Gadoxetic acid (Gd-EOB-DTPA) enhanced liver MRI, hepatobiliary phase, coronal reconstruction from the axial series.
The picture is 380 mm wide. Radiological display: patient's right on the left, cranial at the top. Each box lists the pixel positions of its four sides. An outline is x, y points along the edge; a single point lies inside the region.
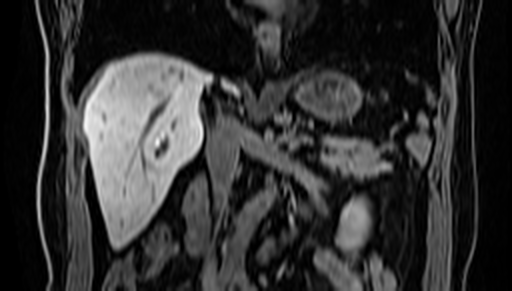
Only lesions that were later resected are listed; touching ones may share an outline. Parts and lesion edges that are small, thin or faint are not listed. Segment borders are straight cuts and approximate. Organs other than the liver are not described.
Findings:
- Segment 6: outline (87, 109) (197, 109) (199, 114) (201, 144) (197, 152) (175, 170) (149, 221) (124, 246) (113, 246) (106, 229) (90, 160) (90, 142) (84, 128) (84, 114)
- Segment 7: outline (136, 53) (165, 53) (167, 57) (179, 57) (187, 65) (193, 65) (195, 69) (207, 73) (209, 79) (199, 94) (197, 108) (88, 108) (88, 102) (106, 65) (110, 65) (112, 61) (120, 61) (122, 57) (134, 57)
This slice passes through no resected lesion.